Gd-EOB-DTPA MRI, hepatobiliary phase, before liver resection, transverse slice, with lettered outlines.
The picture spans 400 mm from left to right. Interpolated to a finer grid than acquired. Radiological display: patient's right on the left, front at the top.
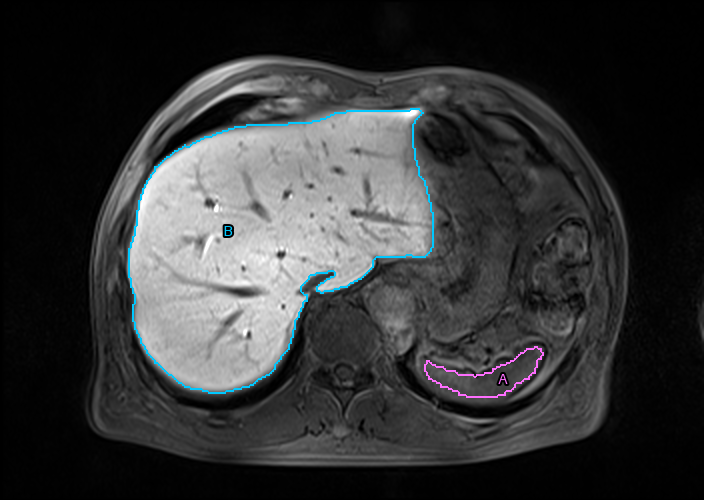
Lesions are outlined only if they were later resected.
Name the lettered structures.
A: spleen
B: liver